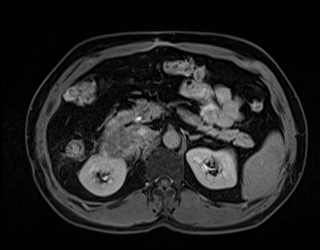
Hepatobiliary-phase MRI of the liver with Gd-EOB-DTPA, axial image.
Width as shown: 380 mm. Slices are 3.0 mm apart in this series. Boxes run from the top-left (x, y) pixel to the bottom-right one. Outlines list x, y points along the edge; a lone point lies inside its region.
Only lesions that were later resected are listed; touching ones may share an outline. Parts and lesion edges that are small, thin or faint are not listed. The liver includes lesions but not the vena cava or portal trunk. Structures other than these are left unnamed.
The spleen lies at outline 275,133 278,134 281,144 281,156 278,171 264,192 251,197 244,196 243,176 245,164 254,155 261,151 267,139 270,138. The right paraspinal musculature is seen at outline 139,193 143,193 148,200 152,196 156,196 160,200 159,211 154,215 155,218 151,221 134,222 130,225 118,225 109,222 97,221 89,214 89,212 93,211 112,211. The left paraspinal musculature occupies outline 187,190 195,194 202,203 218,209 241,210 243,215 219,226 180,222 173,215 175,208 166,208 167,198 173,196 179,203 180,195. The liver lesion occupies outline 115,125 122,128 141,126 151,131 153,141 147,148 141,150 138,160 133,157 128,160 121,160 101,155 100,139 108,127, measuring 67 mm on this slice.